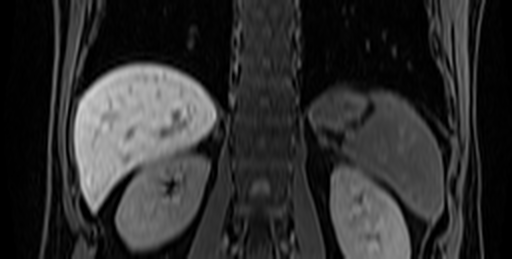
Liver MRI in the hepatobiliary phase after gadoxetic acid, coronal reformatted image.
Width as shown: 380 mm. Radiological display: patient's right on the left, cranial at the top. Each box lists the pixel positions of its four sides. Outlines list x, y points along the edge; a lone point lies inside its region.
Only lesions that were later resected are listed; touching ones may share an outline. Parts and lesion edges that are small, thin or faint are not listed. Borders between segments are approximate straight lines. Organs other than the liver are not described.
{"Couinaud segment VI": "(105, 150)", "Couinaud segment VII": "(135, 92)"}
This slice passes through no resected lesion.